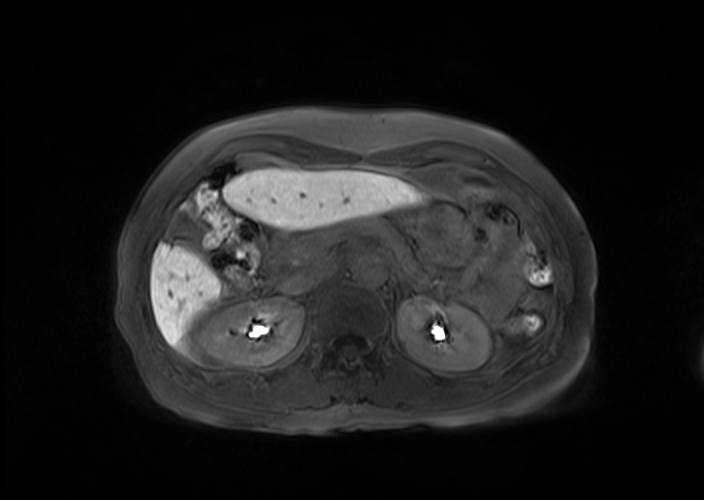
Liver MRI in the hepatobiliary phase after gadoxetic acid, transverse slice.
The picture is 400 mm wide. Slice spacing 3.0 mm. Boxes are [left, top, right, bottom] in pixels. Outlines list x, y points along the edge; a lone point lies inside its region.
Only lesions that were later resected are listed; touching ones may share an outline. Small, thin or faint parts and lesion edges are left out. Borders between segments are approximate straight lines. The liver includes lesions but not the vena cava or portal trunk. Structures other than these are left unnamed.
Liver: [150, 246, 219, 347] and [222, 170, 421, 229]. Right paraspinal musculature: (294, 387). Left paraspinal musculature: (398, 386).
This slice passes through no resected lesion.